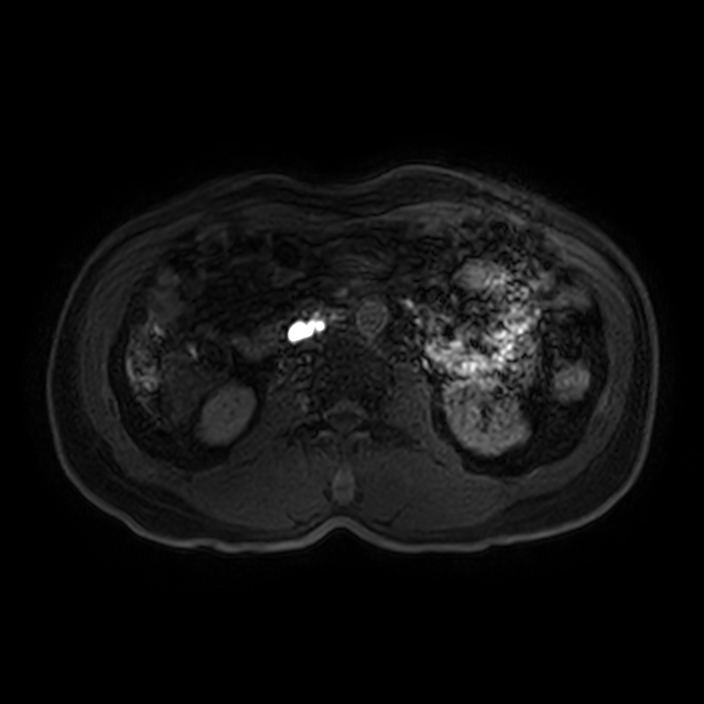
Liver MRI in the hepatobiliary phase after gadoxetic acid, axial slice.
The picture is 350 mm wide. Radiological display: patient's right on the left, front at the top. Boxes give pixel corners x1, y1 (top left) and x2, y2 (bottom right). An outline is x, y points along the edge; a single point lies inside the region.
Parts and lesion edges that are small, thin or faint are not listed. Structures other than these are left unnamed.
{"right paraspinal muscle group (erector spinae)": "outline 298,446 331,452 341,464 337,483 327,488 331,499 317,515 302,517 293,525 244,525 208,511 198,501 196,488 202,482 255,468 268,456", "left paraspinal muscle group (erector spinae)": "outline 404,446 425,452 448,470 503,486 503,503 487,517 425,535 402,535 378,525 366,513 368,492 360,481 358,466 370,452 385,454 389,466 392,450"}